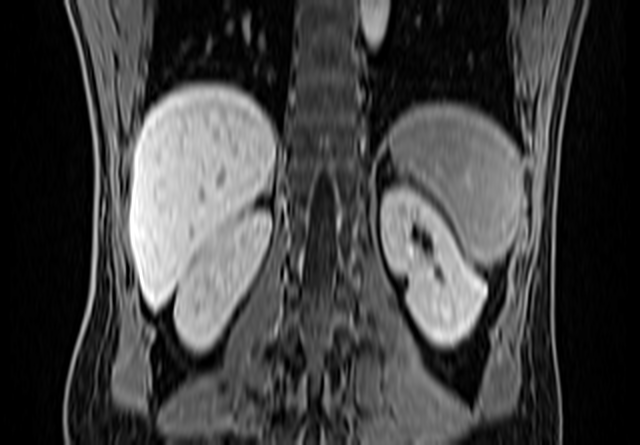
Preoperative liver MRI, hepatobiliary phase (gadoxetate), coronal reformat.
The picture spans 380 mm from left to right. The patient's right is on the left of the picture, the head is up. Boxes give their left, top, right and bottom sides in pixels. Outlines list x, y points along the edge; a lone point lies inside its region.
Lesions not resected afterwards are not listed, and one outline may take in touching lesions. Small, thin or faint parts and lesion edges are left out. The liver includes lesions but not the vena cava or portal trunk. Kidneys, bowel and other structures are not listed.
The liver occupies left=128, top=81, right=273, bottom=307. The spleen lies at left=392, top=101, right=519, bottom=262.
This slice passes through no resected lesion.